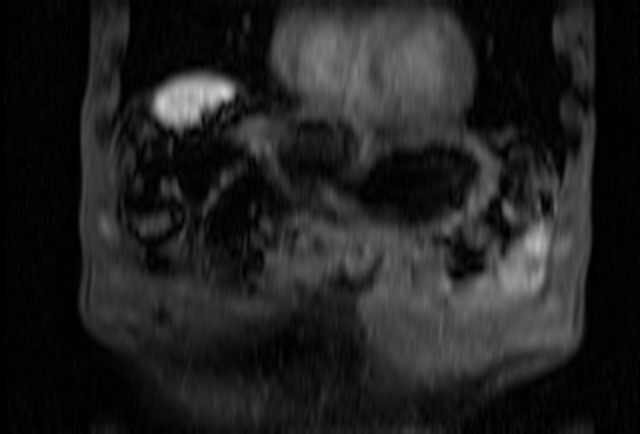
Preoperative liver MRI, hepatobiliary phase (gadoxetate), coronal reformat.
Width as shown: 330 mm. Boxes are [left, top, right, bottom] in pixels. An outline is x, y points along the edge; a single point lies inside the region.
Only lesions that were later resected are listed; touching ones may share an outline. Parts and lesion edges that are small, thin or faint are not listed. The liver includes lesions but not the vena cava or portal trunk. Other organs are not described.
{"liver": "outline 177,68 212,68 215,75 228,75 235,83 233,100 225,101 214,114 205,114 198,128 165,128 162,121 154,120 152,96 163,81 174,79"}
No resected lesion lies on this slice.